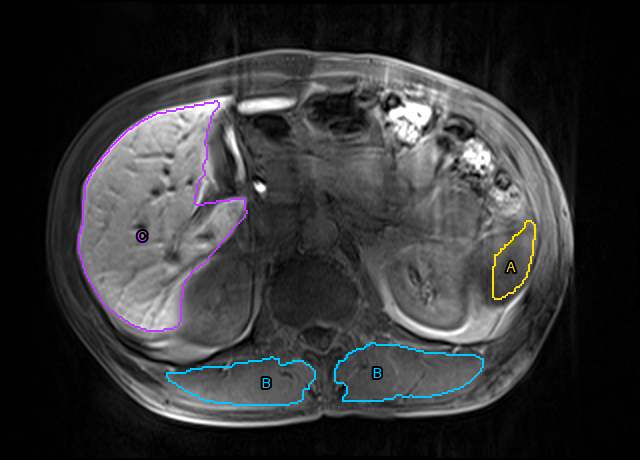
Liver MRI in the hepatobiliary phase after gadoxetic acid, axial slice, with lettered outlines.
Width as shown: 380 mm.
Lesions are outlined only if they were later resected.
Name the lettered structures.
A: spleen
B: paraspinal musculature
C: liver